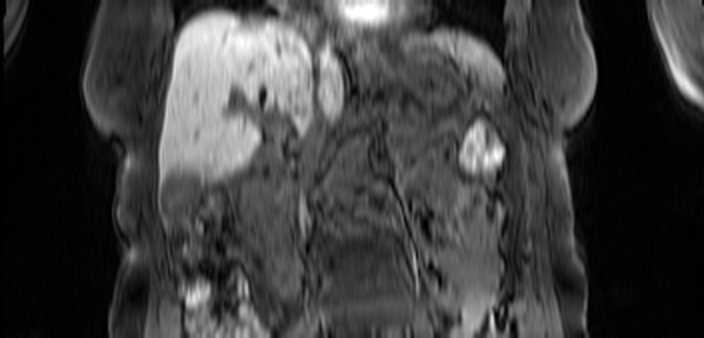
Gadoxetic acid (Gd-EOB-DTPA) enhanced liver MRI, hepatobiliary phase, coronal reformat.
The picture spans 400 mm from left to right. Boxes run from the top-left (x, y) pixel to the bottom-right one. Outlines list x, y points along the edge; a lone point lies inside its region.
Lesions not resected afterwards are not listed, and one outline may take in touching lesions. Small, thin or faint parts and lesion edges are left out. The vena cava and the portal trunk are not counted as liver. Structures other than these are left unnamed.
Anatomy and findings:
- Liver: outline 204,11 223,11 259,32 300,37 311,54 307,98 313,120 299,131 288,125 286,115 251,115 261,146 249,162 234,179 209,184 203,199 195,200 184,216 165,221 158,209 158,143 170,64 180,33 and outline 319,53 332,53 341,64 343,104 340,115 325,115 320,104 320,64 316,61
- Lesion: outline 167,164 192,164 201,175 201,199 195,200 185,215 178,216 176,221 165,221 160,215 160,191; longest diameter 36 mm here; darker than the surrounding parenchyma